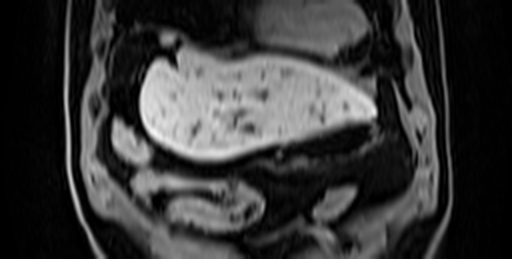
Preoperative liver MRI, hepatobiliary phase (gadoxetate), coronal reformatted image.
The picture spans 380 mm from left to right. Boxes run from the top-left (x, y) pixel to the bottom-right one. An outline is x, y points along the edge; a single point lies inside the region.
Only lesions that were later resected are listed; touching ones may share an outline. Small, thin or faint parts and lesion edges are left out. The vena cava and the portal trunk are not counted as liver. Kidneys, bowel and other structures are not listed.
{"liver": "outline 182,49 209,53 211,61 309,57 309,65 342,73 372,97 377,120 347,120 337,128 313,128 313,136 306,141 284,141 222,165 195,165 184,157 173,157 169,149 155,145 142,128 136,98 142,95 150,61 161,57 178,69 176,57"}
This slice passes through no resected lesion.